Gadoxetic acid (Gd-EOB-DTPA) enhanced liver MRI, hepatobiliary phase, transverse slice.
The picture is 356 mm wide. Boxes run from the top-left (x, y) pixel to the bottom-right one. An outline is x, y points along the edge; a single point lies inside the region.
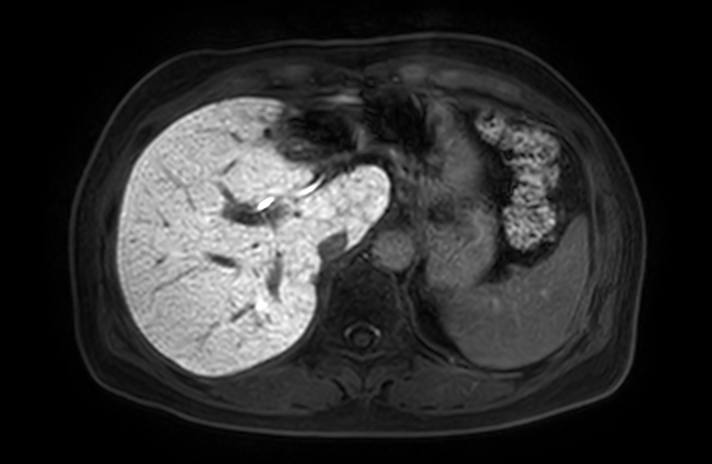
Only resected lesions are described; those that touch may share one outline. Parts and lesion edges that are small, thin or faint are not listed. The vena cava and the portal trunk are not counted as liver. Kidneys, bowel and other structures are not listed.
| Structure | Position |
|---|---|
| liver | outline 234,98 277,102 277,113 263,135 286,162 311,174 307,185 312,192 360,166 375,166 387,176 389,193 385,209 357,243 334,233 315,246 319,260 311,274 315,301 303,331 265,359 212,375 188,369 160,351 138,325 120,279 118,232 126,188 146,148 182,118 |
| spleen | outline 578,218 583,218 585,239 589,240 589,283 583,307 567,335 549,351 521,361 490,363 470,357 448,329 446,294 464,288 499,288 514,278 529,276 536,266 554,257 568,224 |
No resected lesion lies on this slice.